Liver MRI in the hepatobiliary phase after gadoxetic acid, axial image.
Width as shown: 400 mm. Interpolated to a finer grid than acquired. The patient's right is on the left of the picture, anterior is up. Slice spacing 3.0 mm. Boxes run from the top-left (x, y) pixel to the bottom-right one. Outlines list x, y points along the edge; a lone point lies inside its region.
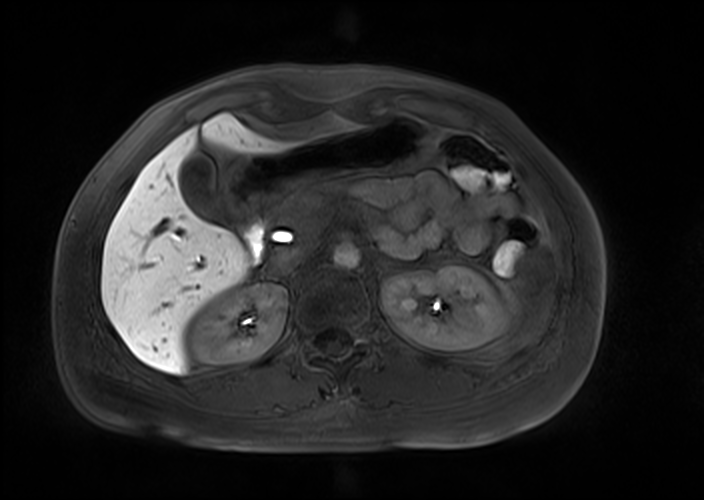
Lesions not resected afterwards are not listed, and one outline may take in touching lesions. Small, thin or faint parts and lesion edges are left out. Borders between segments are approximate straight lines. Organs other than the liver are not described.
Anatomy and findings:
- S3: outline 266,138 273,138 278,142 291,142 297,147 290,147 289,149 284,149 283,151 274,151 273,153 266,153
- S5: outline 194,124 197,124 197,143 179,164 179,193 198,218 237,236 247,256 247,269 239,281 221,289 108,315 102,305 102,256 110,222 132,189 142,166 and outline 220,112 235,114 244,128 254,134 265,136 265,153 252,153 241,149 220,147 215,143 206,141 202,135 202,126 206,120 213,118
- S6: outline 214,290 217,291 189,316 183,326 183,369 179,373 164,371 142,361 128,347 110,319 110,316
No resected lesion lies on this slice.